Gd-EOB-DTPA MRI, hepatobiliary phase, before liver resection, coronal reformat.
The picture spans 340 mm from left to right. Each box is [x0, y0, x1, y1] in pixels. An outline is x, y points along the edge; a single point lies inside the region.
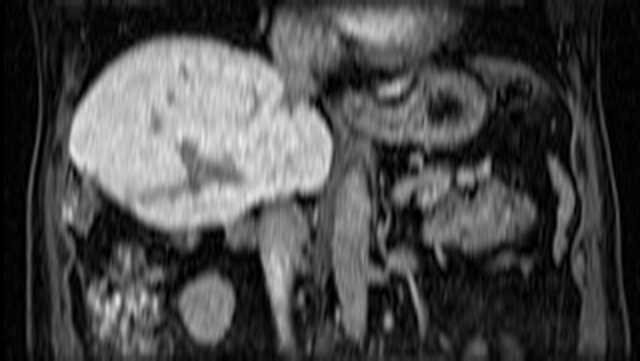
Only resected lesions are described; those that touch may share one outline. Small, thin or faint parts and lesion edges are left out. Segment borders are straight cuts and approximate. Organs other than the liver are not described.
Segment 1 lies at outline 297,96 306,96 309,102 315,102 325,119 333,142 329,179 323,181 322,191 261,191 250,167 250,158 273,124 290,122 288,113. Segment 2: outline 387,79 410,79 411,80 411,88 410,89 401,89 399,91 398,95 377,95 376,91 378,86 384,85 386,83. Segment 5: outline 72,158 249,158 259,190 241,210 240,219 223,219 220,225 203,225 200,230 155,230 152,225 143,225 128,208 121,208 112,196 107,196 102,181 94,174 79,174. Segment 8 is seen at outline 149,39 218,39 233,51 262,56 279,69 281,111 252,157 68,156 70,125 78,102 98,83 101,73.
No lesion that was later resected is cut by this slice.